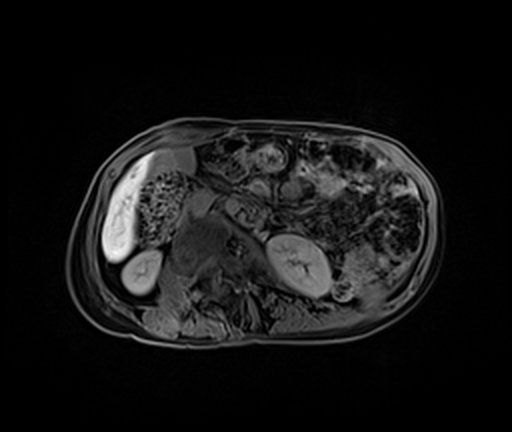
Gd-EOB-DTPA MRI, hepatobiliary phase, before liver resection, axial image.
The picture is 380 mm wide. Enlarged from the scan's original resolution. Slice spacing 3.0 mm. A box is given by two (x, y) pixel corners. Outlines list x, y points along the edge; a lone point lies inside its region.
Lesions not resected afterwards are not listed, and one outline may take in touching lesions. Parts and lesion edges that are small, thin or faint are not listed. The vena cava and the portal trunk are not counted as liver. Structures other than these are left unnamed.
The liver is seen at outline (146, 156) (149, 158) (147, 169) (133, 204) (131, 247) (121, 259) (110, 259) (102, 245) (102, 232) (112, 196) (132, 166). The spleen is seen at outline (372, 284) (385, 284) (385, 295) (383, 296) (383, 299) (376, 301) (373, 305) (360, 305) (360, 302) (358, 301) (358, 292) (362, 288) (371, 286). The paraspinal musculature is seen at outline (214, 306) (225, 312) (229, 322) (229, 335) (225, 339) (185, 333) (178, 333) (175, 339) (160, 339) (142, 325) (146, 310) (175, 312) (185, 320) (192, 308) (201, 314) (204, 310) (213, 310) and outline (248, 296) (251, 296) (251, 299) (255, 302) (255, 309) (257, 310) (257, 313) (259, 314) (259, 325) (257, 326) (257, 329) (255, 331) (252, 331) (250, 329) (252, 318) (250, 317) (250, 314) (248, 313) and outline (270, 292) (278, 302) (301, 300) (310, 312) (329, 312) (314, 302) (333, 302) (355, 310) (357, 315) (327, 329) (304, 327) (268, 333) (274, 320) (268, 315) (270, 308) (262, 309) (260, 300).
This slice passes through no resected lesion.